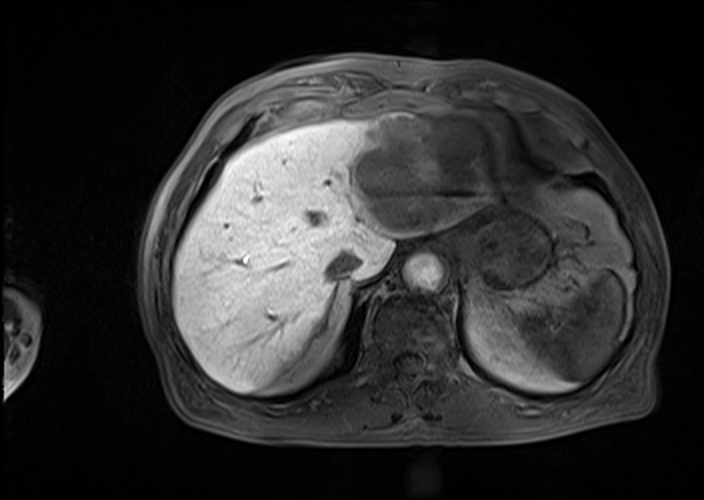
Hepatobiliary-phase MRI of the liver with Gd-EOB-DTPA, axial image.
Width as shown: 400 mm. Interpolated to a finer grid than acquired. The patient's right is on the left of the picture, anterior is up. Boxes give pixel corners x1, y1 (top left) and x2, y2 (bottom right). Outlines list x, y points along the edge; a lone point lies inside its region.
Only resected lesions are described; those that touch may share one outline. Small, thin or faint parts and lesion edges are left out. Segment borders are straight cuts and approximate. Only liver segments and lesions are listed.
Findings:
- Couinaud segment I: outline 362,232 379,232 391,238 395,247 377,273 367,279 352,279 352,272 362,265 362,260 350,251 350,242
- Couinaud segment II: outline 398,112 428,122 461,120 477,124 491,144 495,187 499,192 497,201 453,225 434,229 433,233 388,237 379,231 362,231 338,120 373,120
- Couinaud segment IV: outline 328,120 337,120 355,215 361,228 361,233 349,242 349,247 230,163 250,144
- Couinaud segment VII: outline 318,258 335,258 325,270 325,277 328,282 333,282 333,289 303,349 255,389 230,391 210,379 192,355 172,313 174,268
- Couinaud segment VIII: outline 230,164 339,240 349,251 344,249 335,257 317,259 174,267 196,208
- Hepatic lesion: outline 390,114 403,114 430,130 446,122 463,122 479,138 477,189 455,213 425,233 388,231 370,217 368,202 356,185 358,158 376,147 368,130; lying in Couinaud segment II; 77 mm across on this slice; hypointense to the surrounding liver